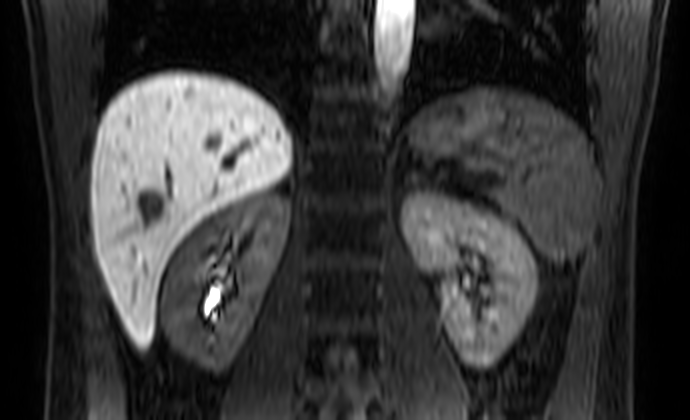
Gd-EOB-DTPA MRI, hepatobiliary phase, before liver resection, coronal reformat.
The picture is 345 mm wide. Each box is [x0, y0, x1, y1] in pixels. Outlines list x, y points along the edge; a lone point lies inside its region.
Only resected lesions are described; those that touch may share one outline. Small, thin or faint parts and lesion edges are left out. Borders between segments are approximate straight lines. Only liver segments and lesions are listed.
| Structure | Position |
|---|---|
| segment VI | outline 94,168 287,170 268,187 215,207 181,237 159,277 153,334 146,347 139,347 112,298 96,254 92,222 |
| segment VII | [92, 72, 291, 167] |
| focal liver lesion | [136, 184, 165, 219]; located in segment VI; 19 mm across on this slice; hypointense relative to the liver |